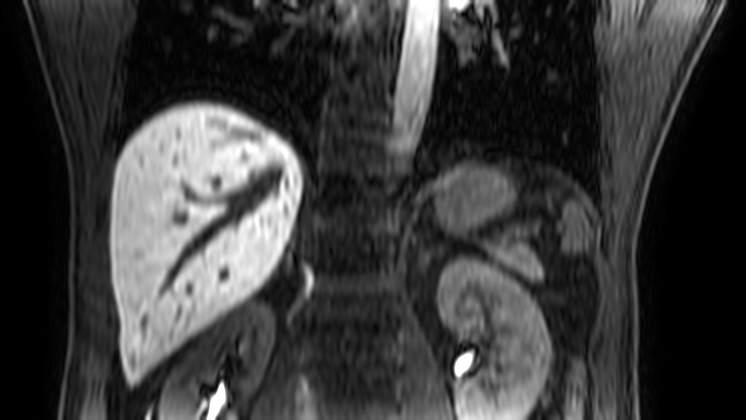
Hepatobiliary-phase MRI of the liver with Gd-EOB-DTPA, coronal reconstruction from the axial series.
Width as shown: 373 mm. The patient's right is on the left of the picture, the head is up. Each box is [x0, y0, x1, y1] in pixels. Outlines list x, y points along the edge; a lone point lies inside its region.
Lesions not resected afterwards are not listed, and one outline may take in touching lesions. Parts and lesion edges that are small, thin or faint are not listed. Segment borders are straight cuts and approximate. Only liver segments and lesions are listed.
Couinaud segment V is seen at outline 116,212 237,212 243,221 231,225 238,247 219,247 216,255 187,265 217,273 189,288 220,288 219,296 241,302 207,319 133,386 120,358 122,317 110,270. Couinaud segment VI lies at outline 238,212 297,212 273,274 252,299 219,295 220,287 189,287 218,278 210,267 189,267 191,260 208,260 219,248 240,246 232,226 244,222. Couinaud segment VII is seen at outline 228,104 246,108 245,114 251,120 264,120 267,128 278,132 297,149 303,173 297,211 238,211 226,202 236,190 226,182 226,113 220,109. Couinaud segment VIII occupies outline 183,100 220,100 227,104 219,109 225,113 225,182 235,190 225,202 237,211 116,211 116,177 122,149 127,140 138,134 132,129 138,128 141,120 156,116 161,108 170,108.
No resected lesion lies on this slice.